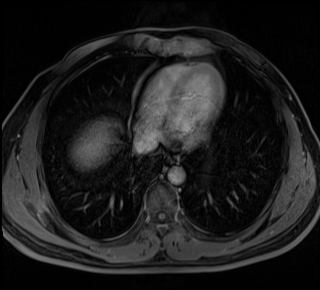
Hepatobiliary-phase MRI of the liver with Gd-EOB-DTPA, axial slice.
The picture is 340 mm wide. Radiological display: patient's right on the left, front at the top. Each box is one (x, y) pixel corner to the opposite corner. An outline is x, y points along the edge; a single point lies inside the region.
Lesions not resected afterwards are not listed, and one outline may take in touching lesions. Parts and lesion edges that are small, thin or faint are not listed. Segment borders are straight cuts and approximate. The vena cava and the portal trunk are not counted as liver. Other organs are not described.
The liver lies at (92, 148).
This slice passes through no resected lesion.